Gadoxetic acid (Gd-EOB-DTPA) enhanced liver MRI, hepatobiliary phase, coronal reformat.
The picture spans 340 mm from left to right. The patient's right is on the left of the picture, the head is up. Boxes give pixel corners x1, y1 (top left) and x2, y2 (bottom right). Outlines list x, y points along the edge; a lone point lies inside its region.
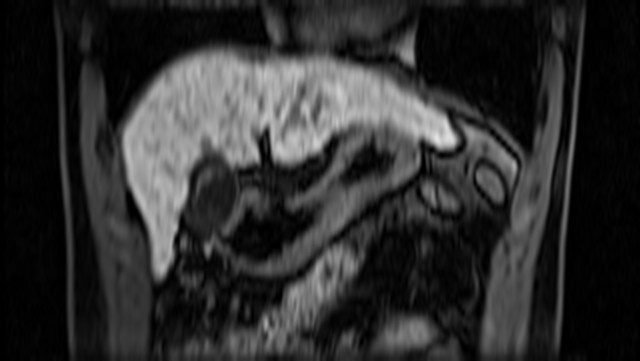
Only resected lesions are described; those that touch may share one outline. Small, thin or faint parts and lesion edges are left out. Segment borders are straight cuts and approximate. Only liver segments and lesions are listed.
{"segment II": "(323, 86)", "segment III": "(296, 135)", "segment IV": "(226, 101)", "segment V": "(155, 159)", "segment VIII": "(160, 109)"}